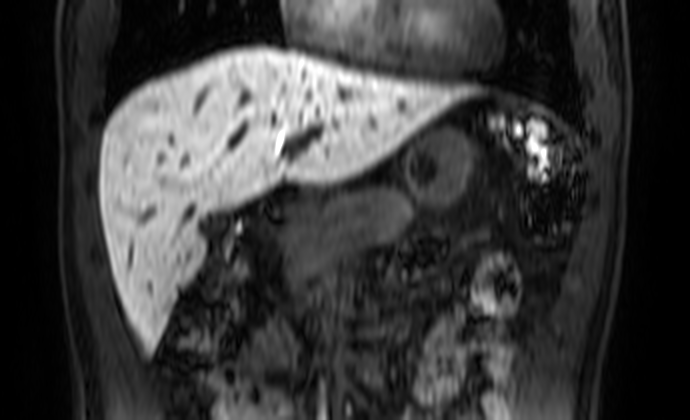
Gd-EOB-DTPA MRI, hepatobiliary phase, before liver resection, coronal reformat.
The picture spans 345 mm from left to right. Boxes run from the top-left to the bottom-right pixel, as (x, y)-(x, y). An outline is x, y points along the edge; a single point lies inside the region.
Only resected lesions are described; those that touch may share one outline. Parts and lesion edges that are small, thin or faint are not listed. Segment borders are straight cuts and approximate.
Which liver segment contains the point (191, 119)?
Segment VIII.
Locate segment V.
Outline (102, 168) (235, 168) (233, 203) (203, 207) (195, 221) (205, 254) (191, 278) (179, 285) (165, 326) (150, 351) (126, 314) (114, 278) (100, 210).
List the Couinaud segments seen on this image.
Segments II, III, IV, V and VIII.